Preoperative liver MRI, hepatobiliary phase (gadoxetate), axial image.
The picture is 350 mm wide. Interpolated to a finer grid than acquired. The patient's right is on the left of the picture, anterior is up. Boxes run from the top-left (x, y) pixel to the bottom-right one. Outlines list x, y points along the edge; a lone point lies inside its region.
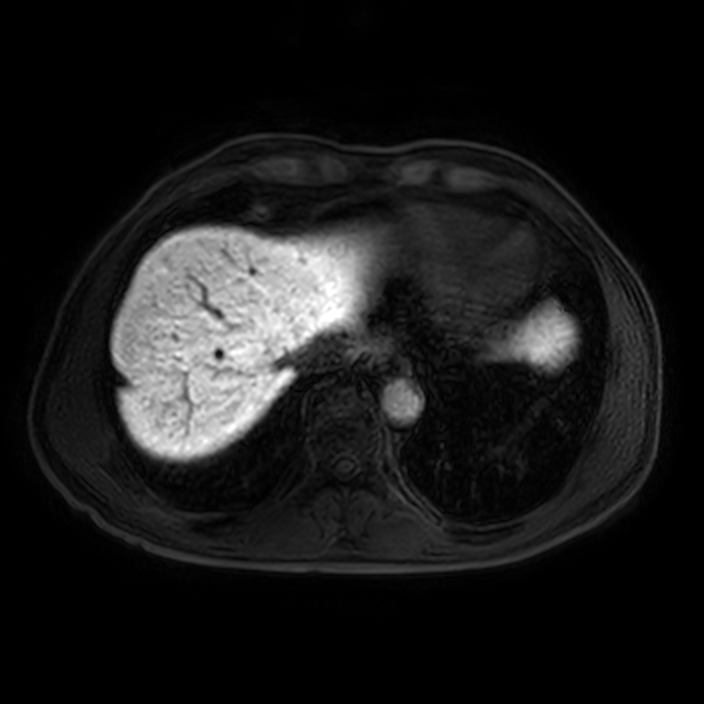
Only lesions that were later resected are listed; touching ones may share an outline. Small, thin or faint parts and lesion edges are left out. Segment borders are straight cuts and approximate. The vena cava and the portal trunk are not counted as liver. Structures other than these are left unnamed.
The liver occupies (112, 228) to (371, 459).
This slice passes through no resected lesion.